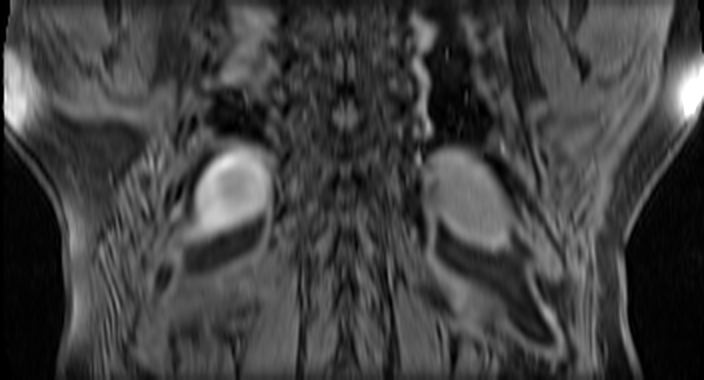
Preoperative liver MRI, hepatobiliary phase (gadoxetate), coronal reformat.
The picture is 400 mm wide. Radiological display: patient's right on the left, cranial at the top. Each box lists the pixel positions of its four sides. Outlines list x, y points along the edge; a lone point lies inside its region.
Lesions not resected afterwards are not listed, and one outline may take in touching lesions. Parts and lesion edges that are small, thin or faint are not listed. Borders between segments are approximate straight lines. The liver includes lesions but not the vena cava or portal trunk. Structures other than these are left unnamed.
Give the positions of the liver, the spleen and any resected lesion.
The liver is seen at outline (229, 148) (259, 149) (263, 167) (269, 170) (265, 175) (269, 180) (265, 209) (254, 221) (237, 226) (234, 231) (193, 231) (191, 236) (182, 236) (189, 227) (200, 225) (196, 215) (200, 199) (196, 186) (202, 188) (212, 159) (222, 158). The spleen lies at outline (450, 159) (467, 174) (482, 174) (497, 191) (505, 212) (501, 217) (505, 236) (494, 247) (490, 242) (475, 242) (452, 225) (444, 209) (448, 191) (442, 188) (440, 178) (440, 170).
No lesion that was later resected is cut by this slice.